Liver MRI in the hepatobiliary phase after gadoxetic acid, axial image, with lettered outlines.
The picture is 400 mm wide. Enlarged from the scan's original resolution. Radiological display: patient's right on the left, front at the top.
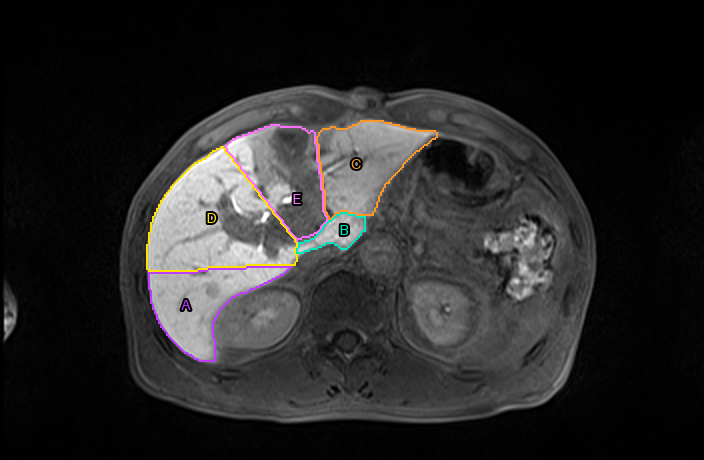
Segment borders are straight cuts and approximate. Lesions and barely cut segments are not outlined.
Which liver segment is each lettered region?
A: segment VI (right posterior section, inferior)
B: segment I (caudate lobe)
C: segment III (left lateral section, inferior)
D: segment V (right anterior section, inferior)
E: segment IV (left medial section)